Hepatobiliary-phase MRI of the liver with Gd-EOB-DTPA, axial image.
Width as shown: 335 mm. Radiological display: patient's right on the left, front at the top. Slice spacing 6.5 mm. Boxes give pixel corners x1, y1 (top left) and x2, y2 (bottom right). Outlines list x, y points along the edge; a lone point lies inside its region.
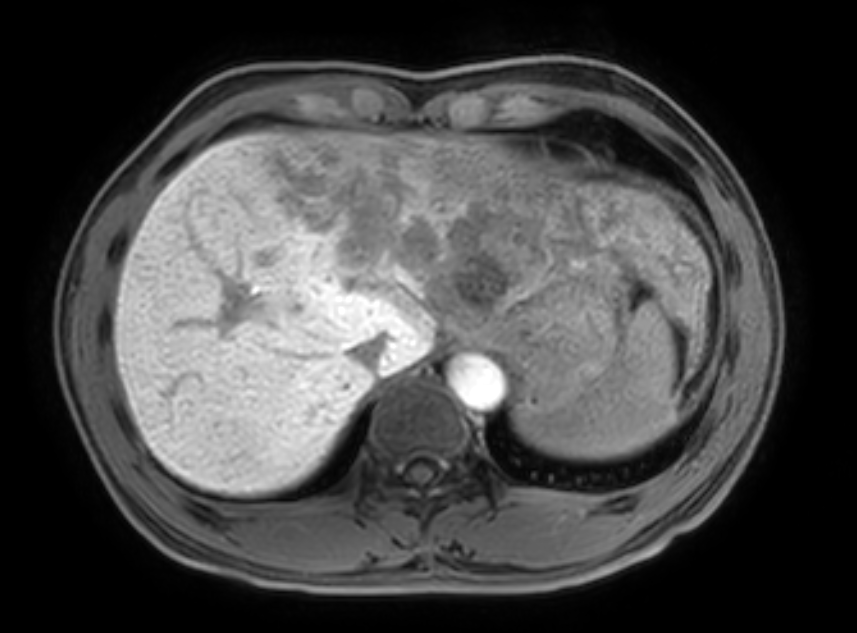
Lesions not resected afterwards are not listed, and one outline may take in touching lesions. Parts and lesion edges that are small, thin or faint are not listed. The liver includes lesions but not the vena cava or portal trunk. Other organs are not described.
The liver is seen at x1=113 y1=132 x2=711 y2=494. The spleen occupies outline 651,305 666,319 674,350 666,423 643,442 600,454 555,450 531,439 528,412 554,409 616,370 632,323. The liver lesion occupies x1=397 y1=201 x2=544 y2=330, 57 mm across on this slice.